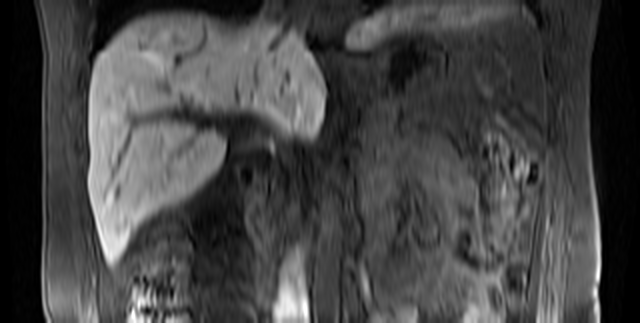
Preoperative liver MRI, hepatobiliary phase (gadoxetate), coronal reformatted image.
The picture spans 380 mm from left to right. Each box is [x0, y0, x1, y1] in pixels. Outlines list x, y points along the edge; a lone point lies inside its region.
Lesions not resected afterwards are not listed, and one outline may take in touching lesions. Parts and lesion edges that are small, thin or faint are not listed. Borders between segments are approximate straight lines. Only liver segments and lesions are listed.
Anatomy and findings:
- S1: (297, 97)
- S2: (365, 33)
- S5: (139, 162)
- S8: (170, 59)